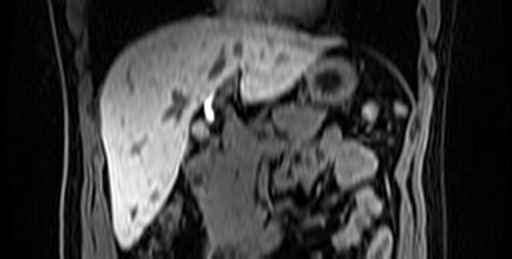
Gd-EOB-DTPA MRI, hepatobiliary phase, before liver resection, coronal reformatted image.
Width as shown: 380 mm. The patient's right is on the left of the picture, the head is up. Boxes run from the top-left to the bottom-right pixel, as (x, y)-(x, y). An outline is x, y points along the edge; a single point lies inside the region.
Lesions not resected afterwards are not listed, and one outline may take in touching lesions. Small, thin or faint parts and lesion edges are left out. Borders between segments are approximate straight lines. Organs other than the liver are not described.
S2 lies at outline (239, 24) (264, 24) (266, 28) (286, 28) (288, 32) (304, 32) (306, 36) (334, 36) (337, 43) (332, 44) (330, 48) (324, 48) (300, 76) (242, 76). S3 occupies outline (242, 77) (295, 77) (295, 79) (288, 88) (285, 88) (282, 92) (277, 92) (274, 96) (265, 96) (262, 100) (242, 100) (240, 91). S4 lies at outline (219, 20) (232, 20) (239, 29) (241, 72) (236, 76) (231, 76) (216, 88) (218, 69) (214, 57) (218, 55) (216, 51) (216, 29). S5 is seen at outline (101, 101) (173, 101) (178, 109) (183, 109) (190, 101) (201, 101) (191, 114) (187, 144) (167, 197) (163, 199) (159, 209) (141, 233) (128, 246) (120, 245) (114, 229) (108, 159) (102, 136). S8 occupies outline (191, 16) (210, 16) (217, 21) (217, 55) (213, 57) (217, 79) (208, 100) (189, 100) (186, 96) (175, 96) (173, 100) (102, 100) (104, 82) (116, 57) (124, 49) (163, 24) (175, 24) (177, 20) (189, 20).
No lesion that was later resected is cut by this slice.